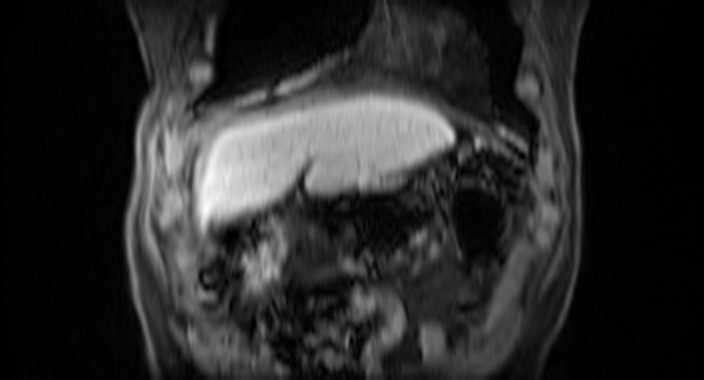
Gadoxetic acid (Gd-EOB-DTPA) enhanced liver MRI, hepatobiliary phase, coronal reformatted image.
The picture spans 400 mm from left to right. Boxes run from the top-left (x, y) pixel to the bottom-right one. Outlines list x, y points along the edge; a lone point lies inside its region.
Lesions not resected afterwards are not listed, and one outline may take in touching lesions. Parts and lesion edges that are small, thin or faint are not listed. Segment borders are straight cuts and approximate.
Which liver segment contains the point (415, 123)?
Couinaud segment II.
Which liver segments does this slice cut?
Couinaud segments II, III and IV.
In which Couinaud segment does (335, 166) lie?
Couinaud segment III.